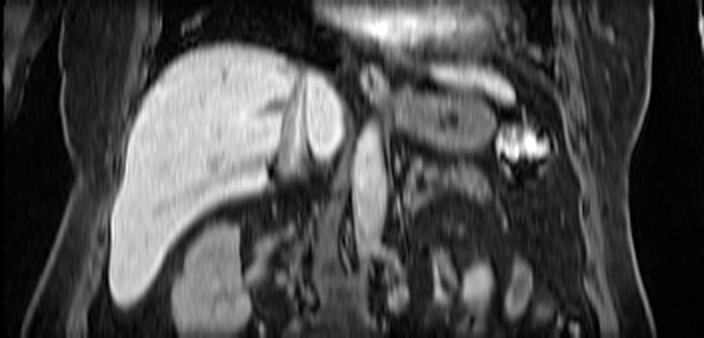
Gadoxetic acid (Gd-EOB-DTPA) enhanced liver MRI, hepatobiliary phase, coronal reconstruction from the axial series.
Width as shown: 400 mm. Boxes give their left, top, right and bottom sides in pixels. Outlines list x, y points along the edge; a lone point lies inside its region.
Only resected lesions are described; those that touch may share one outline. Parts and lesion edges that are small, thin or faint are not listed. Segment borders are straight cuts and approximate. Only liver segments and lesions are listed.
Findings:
- Segment 1: left=302, top=69, right=343, bottom=157
- Segment 2: outline (433, 63) (460, 63) (463, 69) (488, 69) (491, 74) (500, 74) (515, 91) (515, 98) (510, 105) (503, 105) (486, 89) (463, 89) (460, 83) (444, 83) (442, 78) (435, 78) (430, 72)
- Segment 6: outline (128, 153) (270, 153) (271, 157) (263, 159) (267, 183) (261, 194) (233, 194) (230, 200) (221, 200) (218, 205) (203, 210) (163, 254) (163, 262) (145, 294) (126, 311) (119, 311) (110, 289) (108, 270) (112, 212) (124, 178)
- Segment 7: left=142, top=89, right=291, bottom=105
- Segment 8: left=128, top=105, right=287, bottom=153 and left=152, top=48, right=295, bottom=89